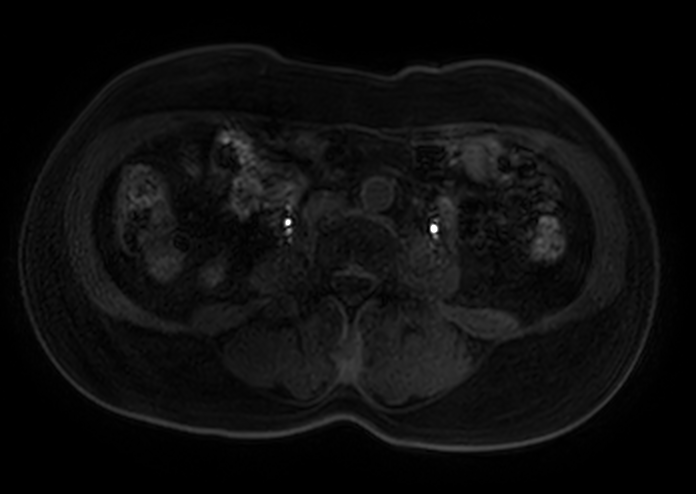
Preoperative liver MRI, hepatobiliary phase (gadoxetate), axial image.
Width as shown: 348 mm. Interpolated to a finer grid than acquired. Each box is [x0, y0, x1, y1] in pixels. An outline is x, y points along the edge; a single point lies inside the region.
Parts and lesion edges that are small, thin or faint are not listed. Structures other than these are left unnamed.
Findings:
- Right paraspinal muscle group (erector spinae): outline 308,314 319,314 329,322 329,343 321,352 327,362 327,373 309,397 294,395 292,388 279,379 252,381 224,357 228,338 252,322 261,322 266,328 289,328 298,320 305,320
- Left paraspinal muscle group (erector spinae): outline 430,306 467,344 471,352 469,367 453,385 439,393 408,395 403,403 386,403 383,393 370,391 366,385 366,318 375,314 395,322 408,334 415,334